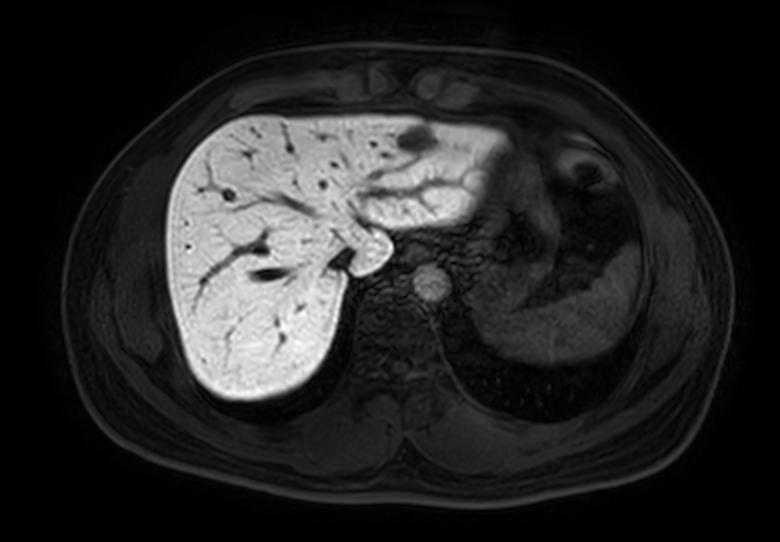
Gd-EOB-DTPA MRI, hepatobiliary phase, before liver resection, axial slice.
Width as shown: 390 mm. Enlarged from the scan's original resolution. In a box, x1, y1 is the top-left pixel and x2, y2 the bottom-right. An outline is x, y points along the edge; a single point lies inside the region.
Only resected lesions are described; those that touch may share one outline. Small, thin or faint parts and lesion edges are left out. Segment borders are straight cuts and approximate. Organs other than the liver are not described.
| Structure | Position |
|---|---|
| S1 | (375, 250) |
| S2 | (402, 172) |
| S4 | (286, 153) |
| S7 | (259, 335) |
| S8 | (223, 222) |
| hepatic lesion | x1=398 y1=126 x2=437 y2=153; in S2; measuring 20 mm on this slice; hypointense to the surrounding liver |